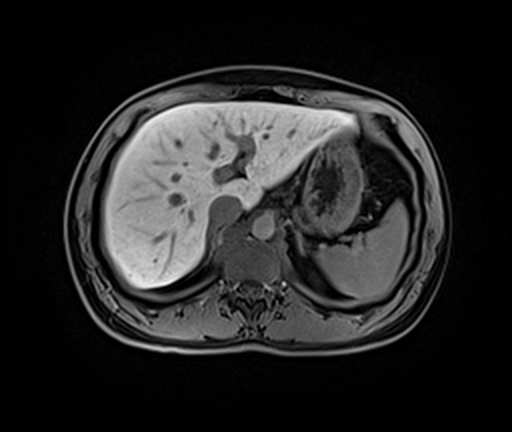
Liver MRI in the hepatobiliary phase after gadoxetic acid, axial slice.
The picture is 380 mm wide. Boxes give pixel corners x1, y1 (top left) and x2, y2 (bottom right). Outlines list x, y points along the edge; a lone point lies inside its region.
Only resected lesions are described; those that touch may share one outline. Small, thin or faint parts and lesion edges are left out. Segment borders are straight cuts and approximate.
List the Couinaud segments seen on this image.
S1, S3, S4, S7 and S8.
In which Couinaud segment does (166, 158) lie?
S8.
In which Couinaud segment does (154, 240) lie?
S7.